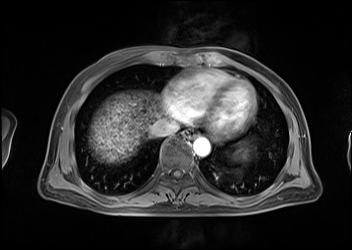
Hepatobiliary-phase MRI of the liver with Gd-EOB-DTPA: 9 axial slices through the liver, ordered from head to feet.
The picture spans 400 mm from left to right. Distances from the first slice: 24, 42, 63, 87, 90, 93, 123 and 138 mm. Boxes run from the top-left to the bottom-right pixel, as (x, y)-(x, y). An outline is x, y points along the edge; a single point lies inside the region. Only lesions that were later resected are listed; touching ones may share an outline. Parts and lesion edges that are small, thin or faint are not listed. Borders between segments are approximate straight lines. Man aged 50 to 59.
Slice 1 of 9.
Shows segments IV, VII and VIII.
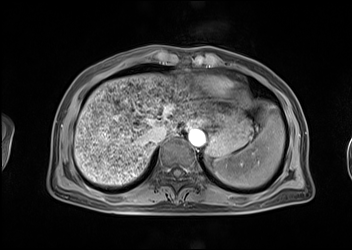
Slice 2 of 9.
Shows segments I, II, IV, VII and VIII.
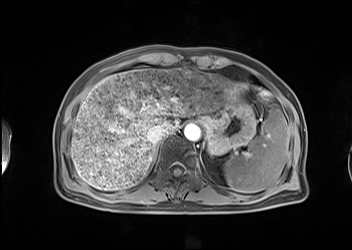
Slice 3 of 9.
Shows segments I, II, IV, VII and VIII.
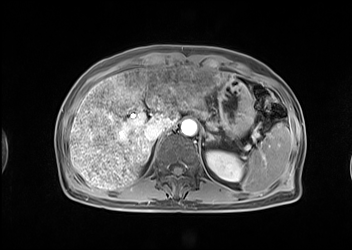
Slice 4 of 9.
Shows segments I, III, IV, V and VI.
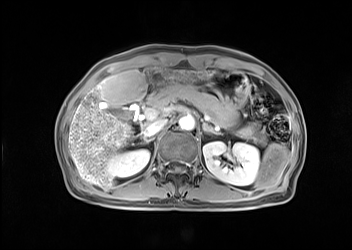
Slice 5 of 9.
Shows segments III, IV, V and VI. Lesion at (101, 69)-(146, 104), lying in segment IV, 55 mm across on this slice.
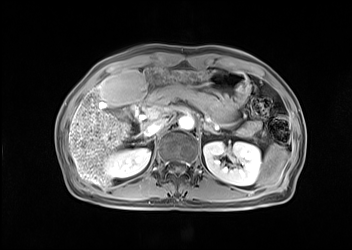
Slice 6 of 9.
Shows segments III, IV, V and VI. Lesion at (99, 69)-(145, 104), located in segment IV, measuring 55 mm on this slice.
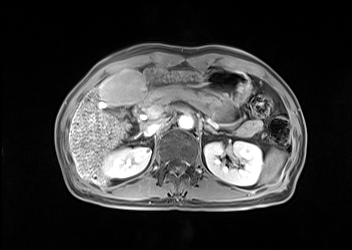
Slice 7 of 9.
Shows segments III, IV, V and VI. Lesion at (99, 69)-(145, 105), located in segment IV, measuring 55 mm on this slice.
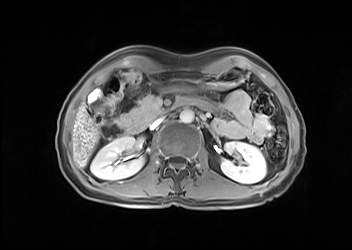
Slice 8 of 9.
Shows the liver.
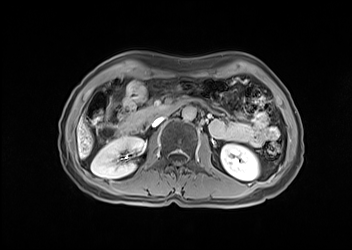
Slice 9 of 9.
Shows the liver.
Overall: lesion in segment IV, up to 59 mm across; later resected. Pathology after resection: hepatocellular carcinoma. Pathology of the surrounding liver: fibrosis or cirrhosis.